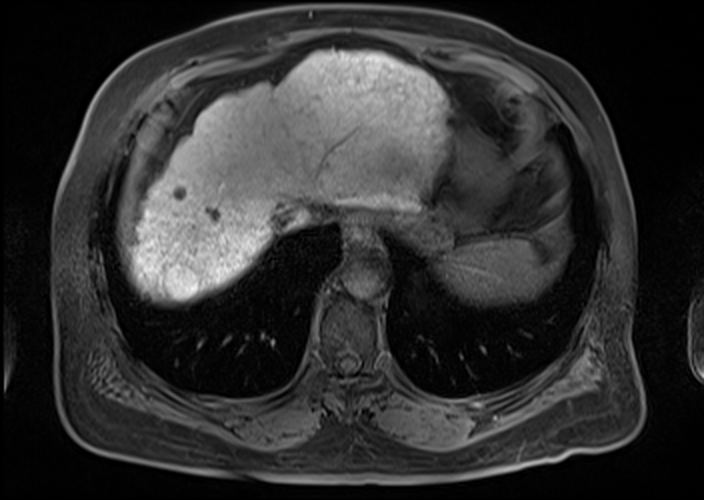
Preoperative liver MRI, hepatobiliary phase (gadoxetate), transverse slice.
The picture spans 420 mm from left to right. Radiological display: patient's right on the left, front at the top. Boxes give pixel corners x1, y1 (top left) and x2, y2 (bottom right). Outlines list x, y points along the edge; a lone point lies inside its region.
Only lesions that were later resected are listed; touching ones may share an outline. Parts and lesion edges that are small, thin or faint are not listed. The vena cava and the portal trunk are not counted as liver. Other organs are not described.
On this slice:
- Liver: x1=134 y1=50 x2=451 y2=301
- Spleen: x1=452 y1=242 x2=545 y2=295
- Liver lesion: x1=164 y1=264 x2=197 y2=301; 23 mm across on this slice